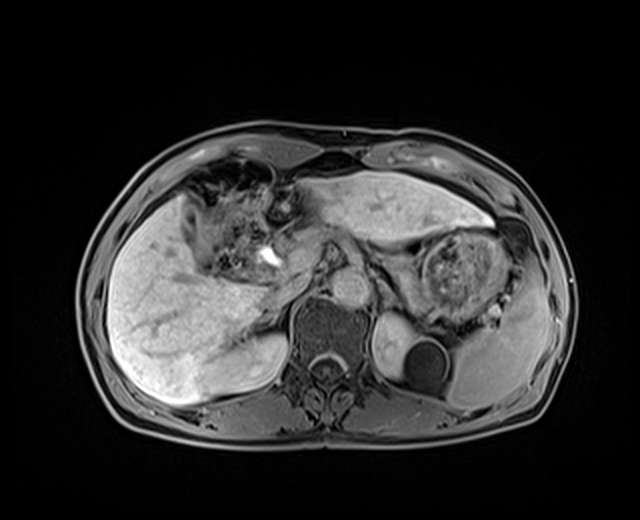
Gadoxetic acid (Gd-EOB-DTPA) enhanced liver MRI, hepatobiliary phase, axial image.
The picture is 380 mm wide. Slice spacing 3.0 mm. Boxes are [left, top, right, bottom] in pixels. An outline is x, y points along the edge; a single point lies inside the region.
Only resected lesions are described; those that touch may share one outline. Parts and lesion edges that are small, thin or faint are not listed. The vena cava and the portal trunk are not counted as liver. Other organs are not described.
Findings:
- Liver: outline 178,194 185,196 179,204 179,241 187,250 197,273 226,286 255,286 261,292 257,300 261,315 227,342 213,393 207,399 189,405 170,405 140,391 116,363 106,335 106,290 120,248 142,222 and outline 364,170 403,172 441,184 489,214 495,225 436,233 401,243 378,243 358,239 320,221 312,202 296,187 300,178 337,178
- Spleen: outline 530,260 535,260 543,270 545,284 545,335 541,349 527,373 495,401 483,407 458,407 452,401 452,394 464,348 495,334 506,323 512,304 524,289 528,275 526,264
This slice passes through no resected lesion.